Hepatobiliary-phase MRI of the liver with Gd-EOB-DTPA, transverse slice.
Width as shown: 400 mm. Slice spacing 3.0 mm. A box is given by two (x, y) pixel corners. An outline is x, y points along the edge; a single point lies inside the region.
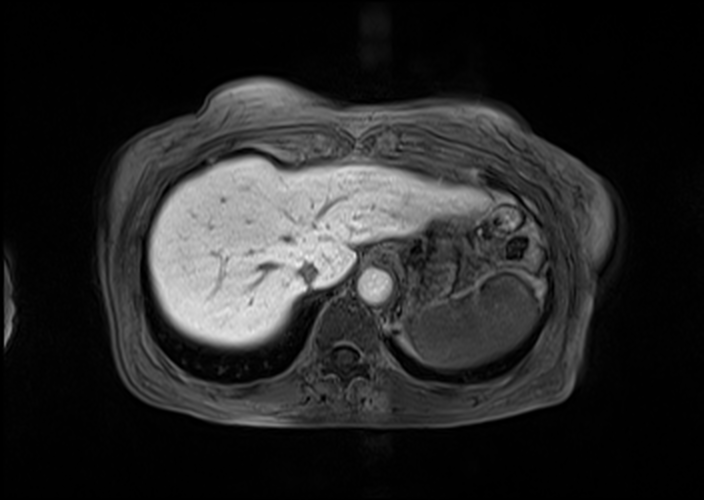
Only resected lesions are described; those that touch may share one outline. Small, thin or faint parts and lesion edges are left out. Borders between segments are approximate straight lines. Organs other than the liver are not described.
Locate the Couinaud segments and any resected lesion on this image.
Couinaud segment I: outline (324, 240) (335, 240) (351, 246) (355, 252) (355, 267) (335, 285) (318, 289) (310, 285) (318, 275) (318, 270) (308, 258) (314, 246). Couinaud segment II: outline (346, 166) (399, 168) (432, 182) (475, 188) (483, 192) (485, 205) (463, 217) (434, 221) (415, 235) (386, 237) (353, 247) (335, 239) (316, 243) (326, 168). Couinaud segment IV: outline (250, 158) (263, 160) (284, 172) (325, 166) (315, 245) (309, 257) (222, 167). Couinaud segment VII occupies outline (152, 266) (299, 270) (305, 280) (305, 289) (293, 298) (283, 321) (269, 335) (255, 341) (218, 341) (198, 337) (176, 323) (162, 303). Couinaud segment VIII lies at outline (218, 166) (243, 188) (307, 258) (307, 267) (250, 269) (152, 265) (152, 234) (164, 204) (178, 188).